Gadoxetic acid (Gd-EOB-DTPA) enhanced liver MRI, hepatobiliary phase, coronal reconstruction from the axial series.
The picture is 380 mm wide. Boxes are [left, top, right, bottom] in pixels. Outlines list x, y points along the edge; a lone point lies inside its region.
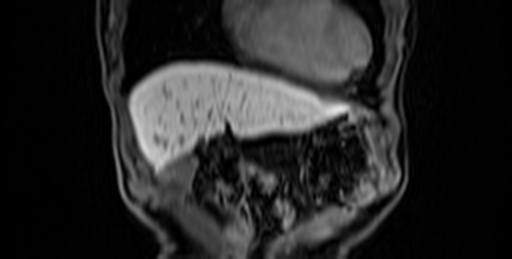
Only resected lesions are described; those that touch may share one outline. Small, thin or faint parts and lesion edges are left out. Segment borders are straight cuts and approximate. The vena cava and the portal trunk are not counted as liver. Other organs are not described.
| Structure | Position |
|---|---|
| liver | outline 200,61 207,61 209,65 231,65 233,69 260,73 263,77 276,77 339,108 300,133 237,137 227,120 222,133 198,137 190,149 178,153 157,169 138,140 130,98 136,86 158,69 166,69 168,65 198,65 |